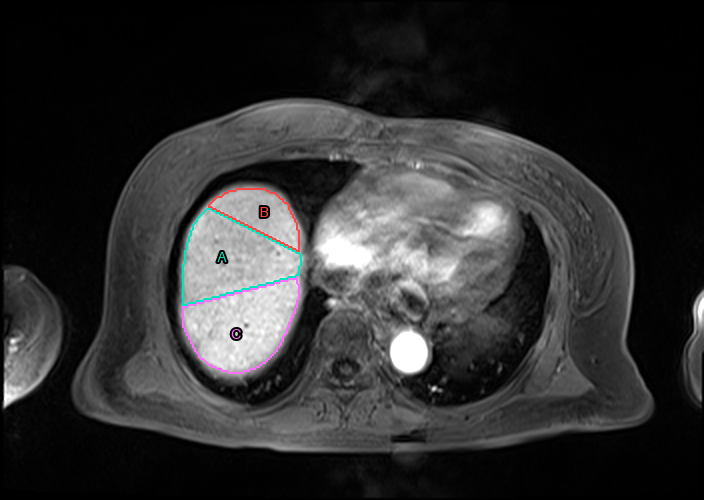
Preoperative liver MRI, hepatobiliary phase (gadoxetate), transverse slice, with lettered outlines.
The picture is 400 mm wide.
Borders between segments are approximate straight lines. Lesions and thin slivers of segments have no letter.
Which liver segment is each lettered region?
A: segment VIII (right anterior section, superior)
B: segment IV (left medial section)
C: segment VII (right posterior section, superior)